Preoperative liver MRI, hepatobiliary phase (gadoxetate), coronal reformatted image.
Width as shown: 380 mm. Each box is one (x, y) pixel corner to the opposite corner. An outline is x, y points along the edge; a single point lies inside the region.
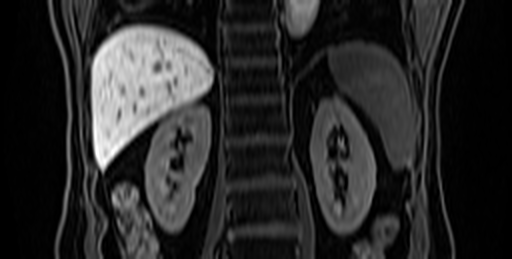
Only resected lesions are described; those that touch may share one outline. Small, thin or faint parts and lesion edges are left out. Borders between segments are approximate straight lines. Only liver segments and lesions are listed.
Segment VI lies at outline 92,81 211,81 211,83 191,104 179,104 177,108 169,108 157,120 153,120 151,124 141,128 126,145 122,145 117,150 115,156 102,168 98,164 94,152. Segment VII occupies (92, 24) to (211, 80).